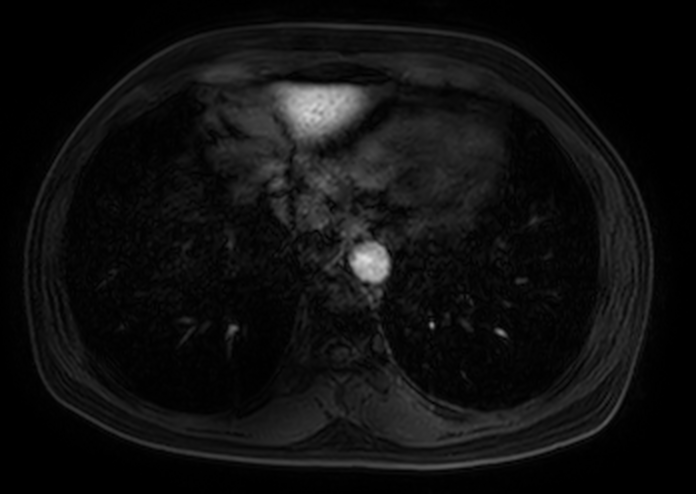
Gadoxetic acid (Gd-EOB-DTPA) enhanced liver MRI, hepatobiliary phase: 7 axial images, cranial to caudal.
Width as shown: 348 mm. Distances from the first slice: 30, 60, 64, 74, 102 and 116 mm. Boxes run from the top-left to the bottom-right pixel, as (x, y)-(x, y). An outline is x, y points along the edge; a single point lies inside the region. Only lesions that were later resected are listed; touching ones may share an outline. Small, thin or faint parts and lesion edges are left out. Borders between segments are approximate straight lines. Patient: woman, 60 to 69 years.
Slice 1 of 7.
Seen here: segment II.
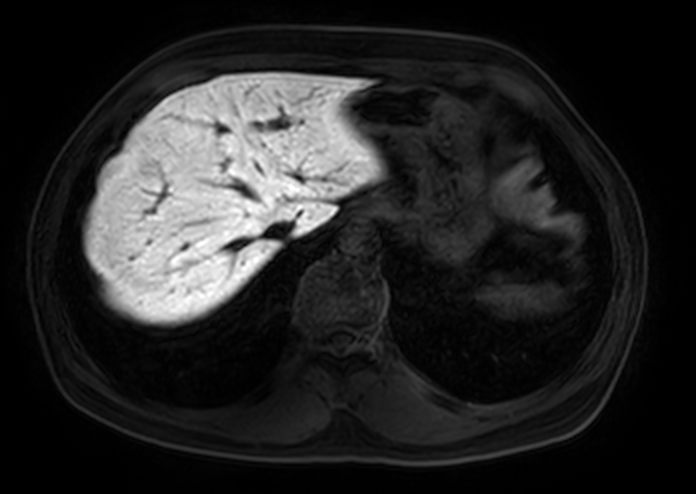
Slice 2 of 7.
Seen here: segments I, II, IV, VII and VIII.
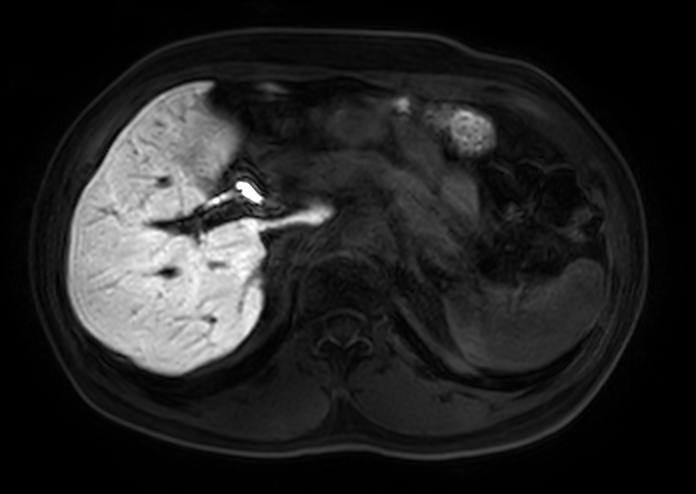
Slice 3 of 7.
Seen here: segments I, IV, V and VI.
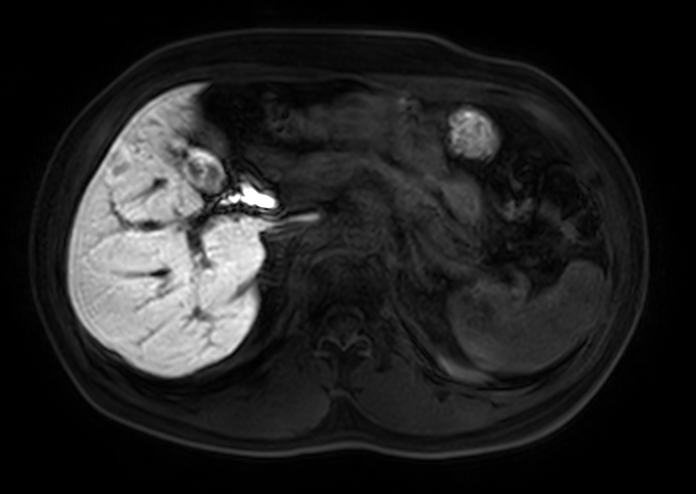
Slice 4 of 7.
Seen here: segments I, IV, V and VI. Hepatic lesion at (100, 140)-(135, 185), located in segment V, measuring 24 mm on this slice.
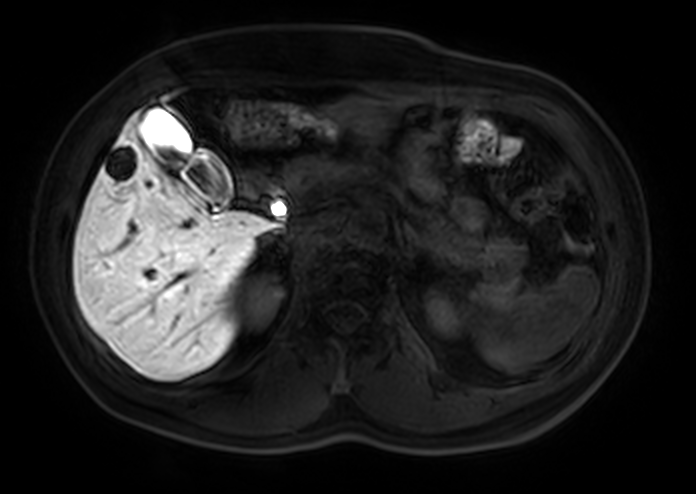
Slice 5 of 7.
Seen here: segments V and VI. Hepatic lesion at (104, 140)-(143, 187), in segment V, measuring 24 mm on this slice, darker than the surrounding parenchyma.
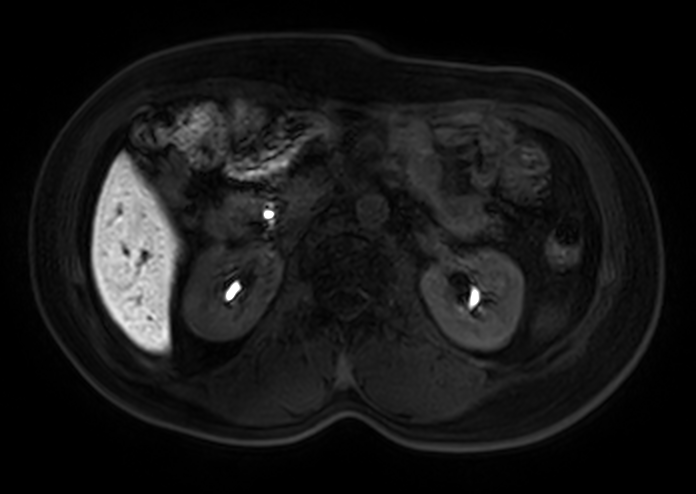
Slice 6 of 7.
Seen here: segments V and VI.
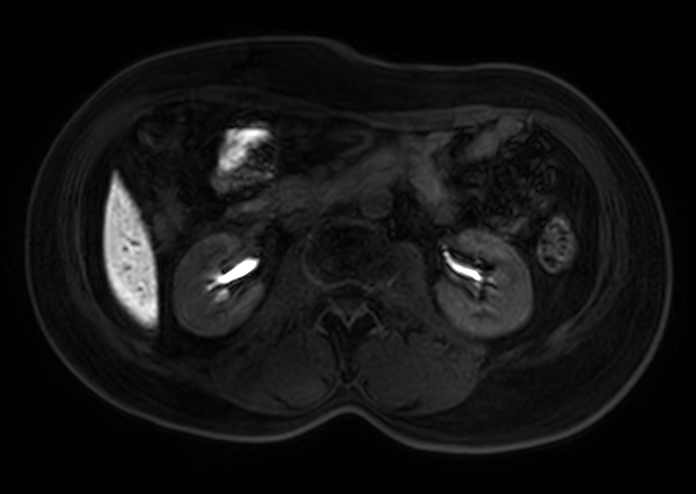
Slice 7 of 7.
Seen here: the liver.
Impression: hepatic lesion in segment V, up to 25 mm across; later resected. Pathology result on record: perivascular epithelioid cell neoplasms.